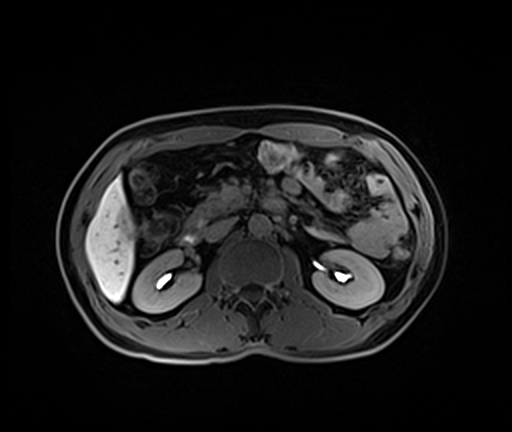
Gd-EOB-DTPA MRI, hepatobiliary phase, before liver resection, axial image.
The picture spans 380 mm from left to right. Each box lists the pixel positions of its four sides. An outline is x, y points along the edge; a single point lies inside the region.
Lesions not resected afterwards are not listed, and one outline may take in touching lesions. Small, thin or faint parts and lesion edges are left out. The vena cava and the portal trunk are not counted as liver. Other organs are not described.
The liver lies at outline (118, 174) (121, 174) (121, 191) (133, 226) (133, 263) (121, 299) (112, 301) (102, 291) (88, 259) (86, 234) (100, 207) (102, 196). The right paraspinal muscle group lies at outline (212, 306) (221, 308) (226, 318) (230, 317) (230, 310) (233, 310) (241, 312) (249, 320) (249, 329) (241, 336) (241, 343) (217, 349) (168, 349) (144, 337) (146, 328) (181, 326) (190, 316). The left paraspinal muscle group lies at outline (290, 302) (303, 302) (336, 316) (355, 320) (359, 329) (353, 339) (337, 347) (304, 347) (274, 343) (272, 336) (262, 327) (262, 318) (272, 310) (281, 316) (284, 306).
No resected lesion lies on this slice.